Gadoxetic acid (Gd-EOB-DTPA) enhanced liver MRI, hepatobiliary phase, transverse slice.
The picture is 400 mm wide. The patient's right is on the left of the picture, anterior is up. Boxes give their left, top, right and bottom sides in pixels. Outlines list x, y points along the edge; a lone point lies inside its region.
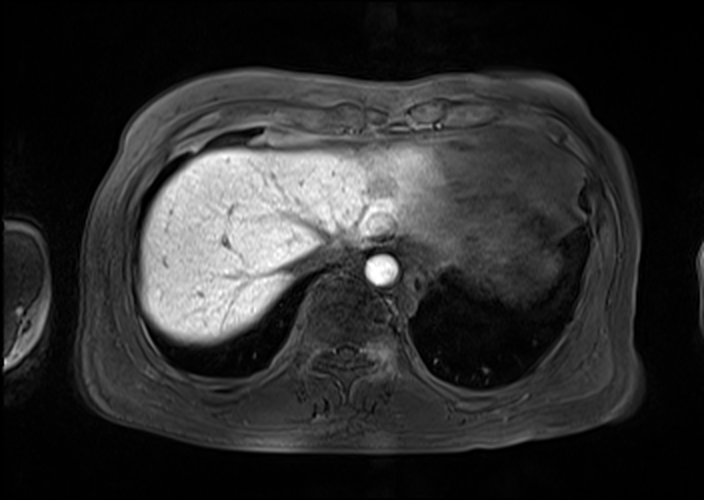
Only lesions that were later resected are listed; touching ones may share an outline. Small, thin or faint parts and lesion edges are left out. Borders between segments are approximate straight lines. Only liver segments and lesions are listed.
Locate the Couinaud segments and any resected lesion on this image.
Segment II is seen at (401, 188). Segment IV is seen at (301, 181). Segment VII is seen at (202, 307). Segment VIII: (212, 217).
No lesion that was later resected is cut by this slice.